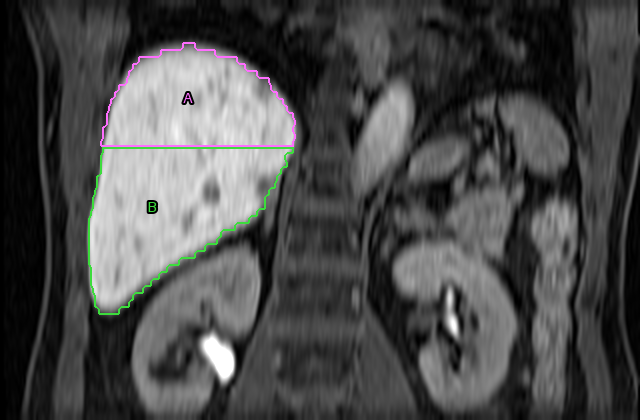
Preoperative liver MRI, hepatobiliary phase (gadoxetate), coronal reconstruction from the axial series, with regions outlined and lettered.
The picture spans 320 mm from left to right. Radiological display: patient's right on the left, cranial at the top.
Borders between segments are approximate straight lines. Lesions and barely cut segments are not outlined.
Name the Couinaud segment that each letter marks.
A: segment 7
B: segment 6